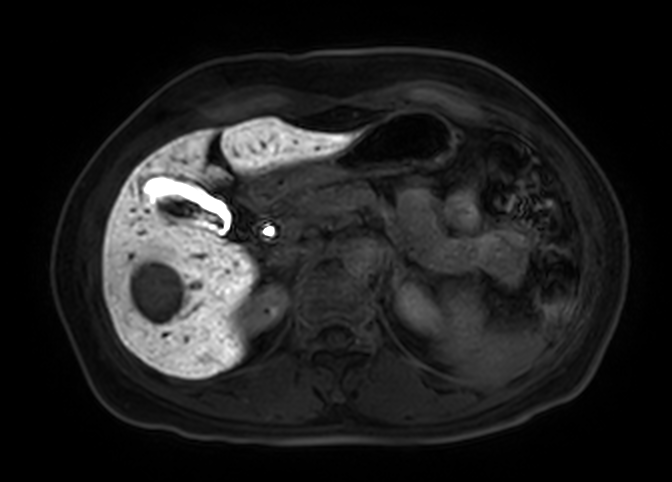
Gd-EOB-DTPA MRI, hepatobiliary phase, before liver resection, axial image.
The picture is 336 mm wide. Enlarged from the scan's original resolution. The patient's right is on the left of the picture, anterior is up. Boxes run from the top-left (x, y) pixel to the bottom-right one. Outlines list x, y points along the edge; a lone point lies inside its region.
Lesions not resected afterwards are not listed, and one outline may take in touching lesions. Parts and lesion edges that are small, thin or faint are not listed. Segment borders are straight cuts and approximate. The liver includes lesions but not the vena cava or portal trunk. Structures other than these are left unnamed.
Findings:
- Liver: outline 196,132 209,134 201,162 203,175 194,179 173,173 148,173 141,188 141,211 170,224 197,228 235,248 249,264 251,281 231,314 233,329 241,342 239,359 205,377 182,377 150,365 118,337 104,299 104,238 122,188 138,166 154,150 and outline 268,116 294,128 324,134 349,134 351,139 347,145 327,155 274,163 257,169 236,169 222,151 224,130
- Spleen: outline 456,284 469,286 481,300 480,336 535,334 541,340 537,355 503,377 462,377 455,365 438,355 438,348 450,331 446,290
- Focal liver lesion: outline 156,260 167,264 185,284 185,305 169,323 148,321 136,309 130,291 132,274 142,264; located in segment VI, partly also segment V; measuring 33 mm on this slice; darker than the surrounding parenchyma